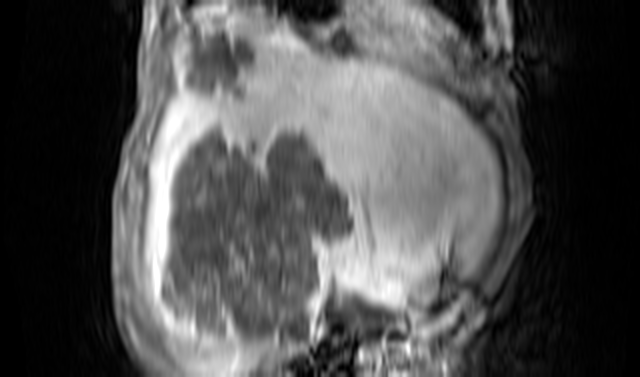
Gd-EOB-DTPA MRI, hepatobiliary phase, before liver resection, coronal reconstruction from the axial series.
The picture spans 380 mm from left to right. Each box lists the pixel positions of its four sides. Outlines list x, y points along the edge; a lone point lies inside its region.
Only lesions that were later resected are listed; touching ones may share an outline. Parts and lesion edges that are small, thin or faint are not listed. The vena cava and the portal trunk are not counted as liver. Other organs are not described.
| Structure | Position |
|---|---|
| liver | left=142, top=0, right=503, bottom=376 |
| liver lesion | left=156, top=124, right=353, bottom=347 and left=180, top=0, right=289, bottom=99; 143 mm across on this slice (largest piece); hypointense relative to the liver |